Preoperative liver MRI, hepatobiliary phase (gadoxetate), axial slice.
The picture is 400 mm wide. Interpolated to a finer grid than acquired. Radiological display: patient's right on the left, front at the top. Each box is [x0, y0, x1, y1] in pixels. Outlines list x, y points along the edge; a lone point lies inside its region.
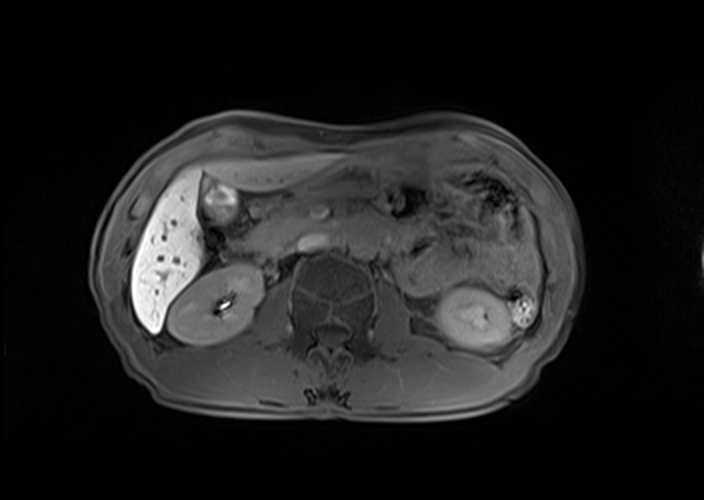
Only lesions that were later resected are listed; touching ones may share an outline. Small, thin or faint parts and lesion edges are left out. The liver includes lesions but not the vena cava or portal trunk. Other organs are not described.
Liver: [132, 162, 203, 333] and [204, 152, 347, 189]. The right paraspinal musculature is seen at [166, 350, 321, 407]. The left paraspinal musculature is seen at [334, 356, 491, 407].